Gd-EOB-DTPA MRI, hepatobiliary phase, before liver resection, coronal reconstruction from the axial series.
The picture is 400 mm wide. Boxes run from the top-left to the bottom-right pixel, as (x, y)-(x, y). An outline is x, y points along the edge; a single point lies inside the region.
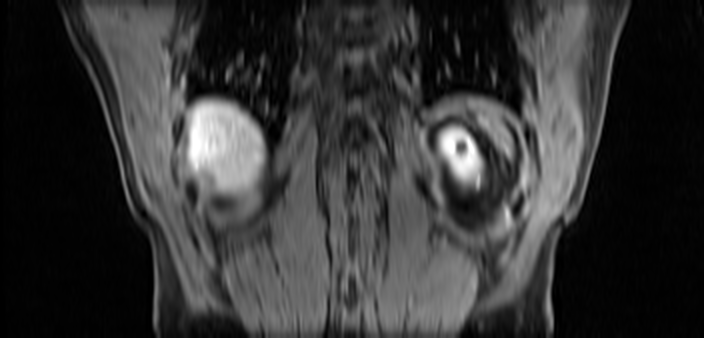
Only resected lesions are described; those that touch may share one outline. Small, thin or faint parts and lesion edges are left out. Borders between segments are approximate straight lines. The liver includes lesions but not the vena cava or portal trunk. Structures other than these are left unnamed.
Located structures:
- Liver: (190, 100)-(261, 189)
- Spleen: outline (483, 116) (488, 116) (490, 121) (498, 121) (501, 127) (507, 128) (505, 135) (509, 138) (510, 147) (499, 147) (498, 143) (494, 141) (492, 133) (484, 130) (486, 122) (482, 120)
This slice passes through no resected lesion.